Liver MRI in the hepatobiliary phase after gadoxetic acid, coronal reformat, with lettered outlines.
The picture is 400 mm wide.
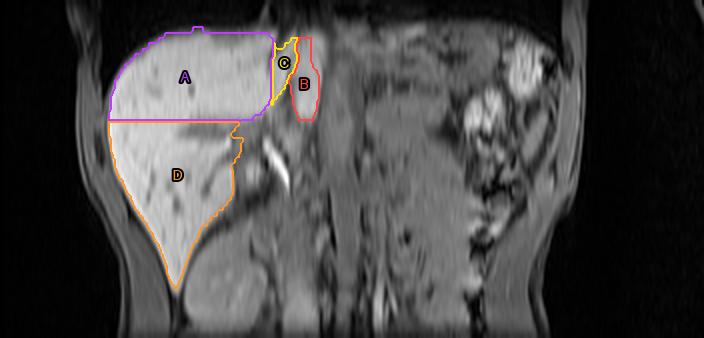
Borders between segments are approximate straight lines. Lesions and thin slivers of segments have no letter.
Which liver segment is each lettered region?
A: Couinaud segment VIII
B: Couinaud segment I
C: Couinaud segment IV
D: Couinaud segment V